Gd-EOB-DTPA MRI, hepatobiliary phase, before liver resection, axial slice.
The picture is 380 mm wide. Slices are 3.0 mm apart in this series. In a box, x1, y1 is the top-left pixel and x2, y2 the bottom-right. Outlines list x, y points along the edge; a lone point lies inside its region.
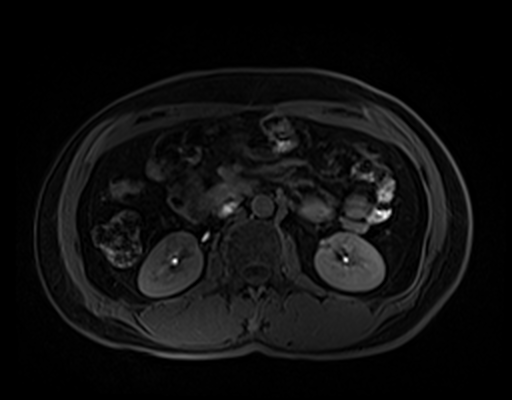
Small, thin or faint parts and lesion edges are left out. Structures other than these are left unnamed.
Anatomy and findings:
- Right paraspinal muscle group: x1=138 y1=294 x2=255 y2=345
- Left paraspinal muscle group: x1=262 y1=294 x2=371 y2=347